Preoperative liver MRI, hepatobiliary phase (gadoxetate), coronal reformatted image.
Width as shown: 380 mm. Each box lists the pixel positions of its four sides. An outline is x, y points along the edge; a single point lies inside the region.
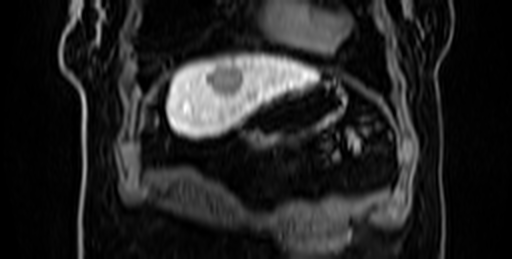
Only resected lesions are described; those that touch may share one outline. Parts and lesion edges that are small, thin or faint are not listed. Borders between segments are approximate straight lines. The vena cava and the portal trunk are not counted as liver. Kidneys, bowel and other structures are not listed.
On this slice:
- Liver: outline (242, 53) (267, 53) (269, 57) (299, 61) (301, 65) (315, 69) (317, 79) (302, 88) (291, 88) (273, 96) (247, 112) (237, 124) (223, 128) (212, 137) (187, 137) (185, 133) (177, 133) (170, 124) (168, 98) (180, 69) (194, 65) (196, 61) (224, 61) (226, 57) (240, 57)
- Liver lesion: outline (214, 69) (241, 69) (243, 83) (234, 100) (223, 100) (218, 92) (212, 91) (206, 78) and outline (230, 57) (237, 57) (237, 63) (236, 64) (231, 64) (230, 63); in segments II and III; longest diameter 28 mm here (largest piece); hypointense to the surrounding liver